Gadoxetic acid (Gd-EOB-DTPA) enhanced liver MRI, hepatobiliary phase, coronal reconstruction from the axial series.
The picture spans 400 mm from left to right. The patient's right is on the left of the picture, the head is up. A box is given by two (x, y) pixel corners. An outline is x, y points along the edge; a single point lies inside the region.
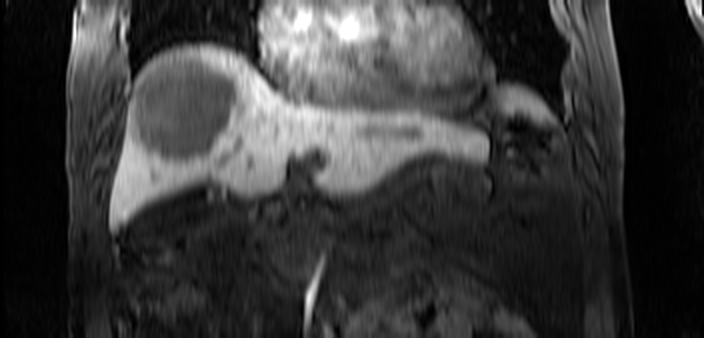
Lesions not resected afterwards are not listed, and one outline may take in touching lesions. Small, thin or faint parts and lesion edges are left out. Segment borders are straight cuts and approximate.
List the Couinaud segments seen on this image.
Couinaud segments II, III, IV, V and VIII.
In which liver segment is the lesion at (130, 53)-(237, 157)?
Couinaud segment VIII.
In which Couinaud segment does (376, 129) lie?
Couinaud segment II.
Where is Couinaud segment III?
Outline (345, 147) (485, 148) (487, 157) (450, 157) (448, 152) (419, 152) (417, 157) (405, 157) (402, 163) (383, 173) (376, 184) (363, 189) (361, 194) (328, 194) (316, 183) (316, 175).
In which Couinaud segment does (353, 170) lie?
Couinaud segment III.